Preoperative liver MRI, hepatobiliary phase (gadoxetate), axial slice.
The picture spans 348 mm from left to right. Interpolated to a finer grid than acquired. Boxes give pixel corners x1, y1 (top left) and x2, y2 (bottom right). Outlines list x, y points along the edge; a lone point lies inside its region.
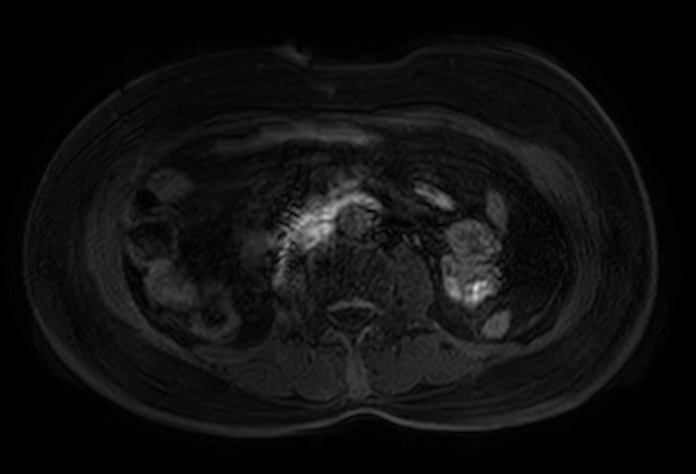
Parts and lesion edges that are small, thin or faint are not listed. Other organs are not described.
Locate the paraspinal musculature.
The right paraspinal musculature is seen at x1=230 y1=340 x2=343 y2=399. The left paraspinal musculature lies at x1=366 y1=334 x2=467 y2=391.